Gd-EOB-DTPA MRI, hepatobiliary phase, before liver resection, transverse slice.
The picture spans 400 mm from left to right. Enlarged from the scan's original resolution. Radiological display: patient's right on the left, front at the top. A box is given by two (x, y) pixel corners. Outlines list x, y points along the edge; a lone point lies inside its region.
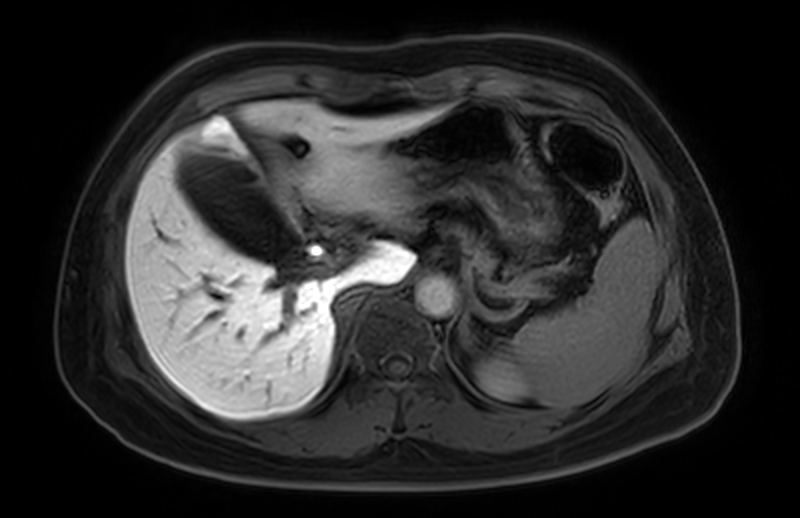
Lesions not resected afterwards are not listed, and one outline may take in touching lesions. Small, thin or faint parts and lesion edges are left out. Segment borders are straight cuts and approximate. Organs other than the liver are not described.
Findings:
- Segment 1: outline (378, 242) (399, 244) (409, 250) (415, 256) (409, 271) (393, 283) (360, 281) (340, 287) (336, 278) (367, 258)
- Segment 3: outline (454, 98) (459, 101) (437, 119) (375, 146) (385, 194) (379, 207) (346, 207) (322, 197) (312, 187) (308, 173) (312, 146) (292, 129) (288, 102) (311, 102) (330, 114) (346, 118) (387, 118) (417, 114)
- Segment 4: outline (262, 102) (287, 102) (287, 117) (295, 133) (266, 133) (242, 117) (242, 108)
- Segment 5: outline (160, 156) (173, 164) (173, 183) (205, 229) (232, 252) (267, 266) (271, 275) (265, 285) (281, 297) (132, 305) (126, 281) (128, 222) (140, 182) and outline (332, 278) (337, 280) (339, 289) (331, 297) (314, 297) (313, 299) (298, 297) (298, 290) (306, 282) (325, 282)
- Segment 6: outline (228, 298) (281, 298) (284, 316) (294, 313) (298, 298) (331, 298) (333, 341) (327, 371) (321, 387) (303, 405) (257, 417) (220, 415) (194, 401) (158, 367) (142, 339) (132, 306) (201, 304)
No resected lesion lies on this slice.